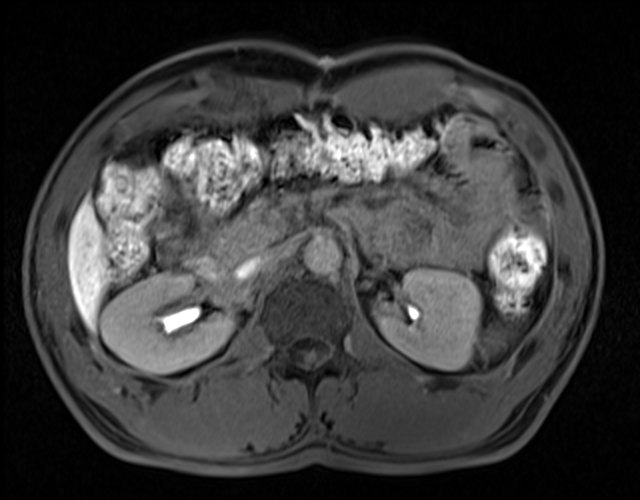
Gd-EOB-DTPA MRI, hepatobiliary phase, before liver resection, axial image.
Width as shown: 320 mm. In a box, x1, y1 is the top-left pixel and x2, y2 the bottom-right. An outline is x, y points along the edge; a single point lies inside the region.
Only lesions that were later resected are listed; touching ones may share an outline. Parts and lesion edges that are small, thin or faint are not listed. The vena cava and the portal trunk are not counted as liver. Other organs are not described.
{"liver": "outline 84,202 91,206 101,232 103,283 93,323 84,319 76,303 68,259 70,230", "right back muscle group (paraspinal)": "outline 248,376 261,376 272,382 285,380 303,390 303,411 285,441 275,447 268,445 265,451 254,449 250,443 233,455 202,455 174,449 152,437 146,406 153,406 162,394 204,380", "left back muscle group (paraspinal)": "outline 374,366 407,370 419,376 432,394 483,392 491,404 487,429 469,441 421,449 388,449 383,441 358,443 351,435 344,437 322,411 320,388 330,380 345,384"}
No lesion that was later resected is cut by this slice.